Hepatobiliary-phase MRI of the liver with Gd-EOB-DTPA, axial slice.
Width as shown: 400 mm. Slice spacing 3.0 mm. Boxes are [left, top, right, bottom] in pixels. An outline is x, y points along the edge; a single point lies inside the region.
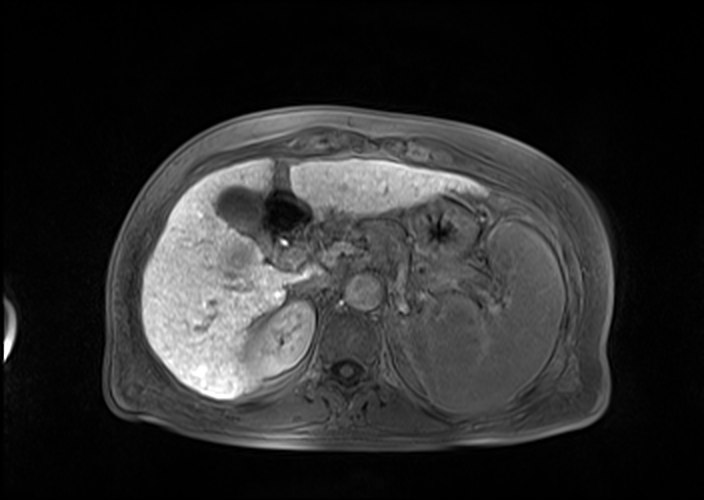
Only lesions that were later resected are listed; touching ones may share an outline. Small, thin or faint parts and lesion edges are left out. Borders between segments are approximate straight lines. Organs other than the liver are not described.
{"Couinaud segment III": "outline 306,160 389,160 423,166 469,178 483,186 485,193 442,193 422,199 409,209 379,215 318,209 296,199 292,191 290,168", "Couinaud segment IV": "outline 252,160 269,160 269,163 273,166 273,175 263,189 259,191 252,191 243,187 224,189 215,198 215,205 200,197 197,193 190,191 208,174 218,170 227,170 232,166 245,164", "Couinaud segment V": "outline 186,192 193,192 213,204 227,227 253,240 263,261 275,266 287,281 140,309 140,286 144,285 148,260 156,251 164,228 168,227 172,210", "Couinaud segment VI": "outline 284,282 283,301 258,313 243,330 235,357 245,385 235,397 204,395 180,381 156,355 146,337 144,320 140,319 140,310", "lesion": "outline 234,242 243,242 244,244 247,244 255,254 255,261 253,262 251,269 241,277 234,277 233,275 230,275 222,265 222,254 224,253 224,250; lying in Couinaud segment V; measuring 21 mm on this slice; hypointense relative to the liver"}